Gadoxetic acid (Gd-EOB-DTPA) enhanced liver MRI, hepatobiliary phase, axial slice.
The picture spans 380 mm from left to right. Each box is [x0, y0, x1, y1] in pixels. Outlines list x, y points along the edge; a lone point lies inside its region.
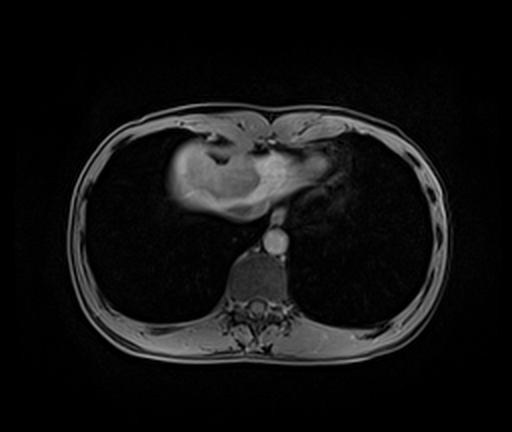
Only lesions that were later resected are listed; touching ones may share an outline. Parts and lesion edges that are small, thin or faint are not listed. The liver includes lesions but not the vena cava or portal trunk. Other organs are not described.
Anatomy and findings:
- Liver: outline 190,144 203,146 205,153 218,164 227,164 238,152 247,154 252,160 279,154 295,166 301,179 291,191 277,197 260,197 255,201 234,199 221,209 194,205 178,197 174,189 176,160 180,152
- Lesion: outline 194,146 199,146 218,164 227,164 238,152 247,154 255,164 259,183 243,199 216,199 209,191 196,187 188,175 186,158 188,150; 58 mm across on this slice